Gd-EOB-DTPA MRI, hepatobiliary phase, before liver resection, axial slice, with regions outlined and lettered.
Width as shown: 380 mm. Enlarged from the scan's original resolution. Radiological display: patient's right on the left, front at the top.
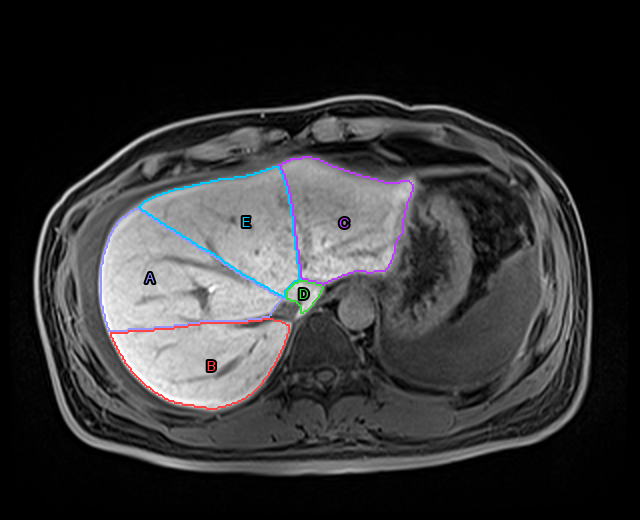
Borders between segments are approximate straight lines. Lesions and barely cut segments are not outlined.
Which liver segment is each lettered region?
A: Couinaud segment VIII
B: Couinaud segment VII
C: Couinaud segment II
D: Couinaud segment I
E: Couinaud segment IV